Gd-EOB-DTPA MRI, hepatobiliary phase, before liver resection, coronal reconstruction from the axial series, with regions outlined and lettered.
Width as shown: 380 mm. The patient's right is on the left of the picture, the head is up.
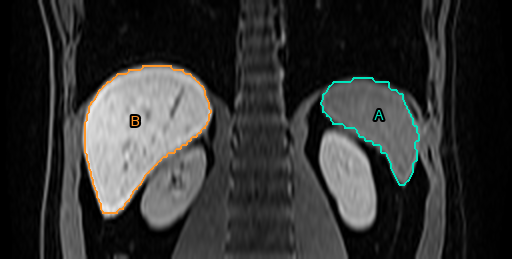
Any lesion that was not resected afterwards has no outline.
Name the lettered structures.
A: spleen
B: liver